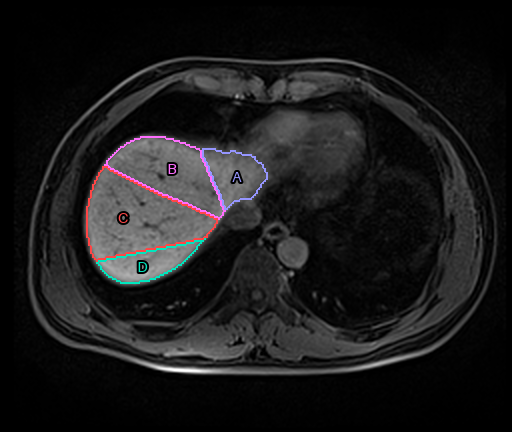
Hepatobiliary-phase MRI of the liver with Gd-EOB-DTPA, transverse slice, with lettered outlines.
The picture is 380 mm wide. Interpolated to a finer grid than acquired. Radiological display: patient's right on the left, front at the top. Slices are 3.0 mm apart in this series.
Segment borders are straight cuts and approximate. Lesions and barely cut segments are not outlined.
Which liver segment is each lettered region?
A: segment 2
B: segment 4
C: segment 8
D: segment 7